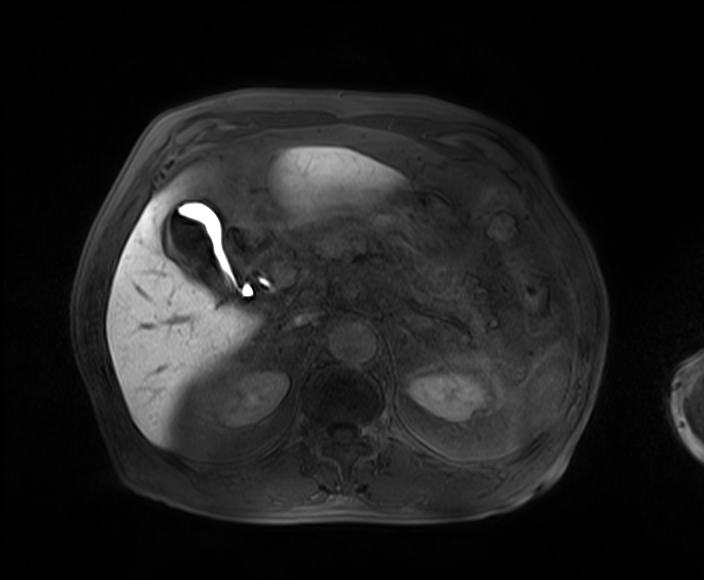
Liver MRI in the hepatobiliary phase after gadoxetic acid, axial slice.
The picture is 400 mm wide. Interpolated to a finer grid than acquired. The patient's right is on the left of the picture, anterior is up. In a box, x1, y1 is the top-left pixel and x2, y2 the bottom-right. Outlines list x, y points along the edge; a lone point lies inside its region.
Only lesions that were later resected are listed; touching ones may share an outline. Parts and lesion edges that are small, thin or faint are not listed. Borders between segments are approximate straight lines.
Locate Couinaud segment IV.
Outline 190,168 193,170 193,173 191,174 191,183 189,184 189,187 187,188 187,191 179,198 179,201 176,201 175,199 172,199 164,190 174,180 177,180 184,172 187,172.
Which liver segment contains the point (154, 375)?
Couinaud segment VI.
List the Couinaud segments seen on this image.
Couinaud segments III, IV, V and VI.